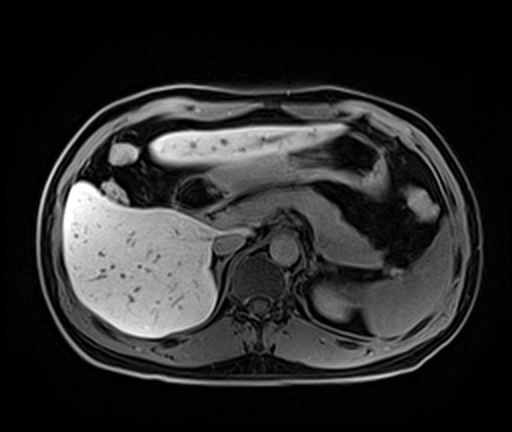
Preoperative liver MRI, hepatobiliary phase (gadoxetate), axial slice.
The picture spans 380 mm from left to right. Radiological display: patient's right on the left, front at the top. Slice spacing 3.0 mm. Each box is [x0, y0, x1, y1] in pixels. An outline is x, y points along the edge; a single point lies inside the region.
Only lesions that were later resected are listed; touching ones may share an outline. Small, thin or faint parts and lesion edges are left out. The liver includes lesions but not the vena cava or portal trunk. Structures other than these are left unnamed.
The liver lies at box [62, 184, 219, 335] and box [148, 122, 349, 169] and point (242, 228). Spleen: outline 444,220 449,222 449,263 435,301 405,329 393,335 372,333 364,317 366,290 374,282 393,280 411,272 434,245.